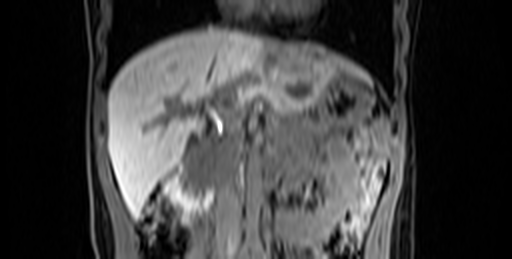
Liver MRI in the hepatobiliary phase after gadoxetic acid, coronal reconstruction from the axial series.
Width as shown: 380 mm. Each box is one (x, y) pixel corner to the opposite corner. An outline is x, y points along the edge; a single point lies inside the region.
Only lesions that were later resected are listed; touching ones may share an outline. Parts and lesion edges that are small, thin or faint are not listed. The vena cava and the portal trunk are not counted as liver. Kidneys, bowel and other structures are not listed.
The liver is seen at outline 177,32 246,32 277,45 321,45 357,61 367,79 339,72 301,112 274,112 274,102 262,92 234,104 244,83 240,76 199,104 173,104 174,113 188,113 195,124 177,164 157,179 135,218 108,148 108,98 120,69 136,53. The spleen lies at (372, 121) to (389, 157). Lesion: (276, 77) to (311, 104), measuring 28 mm on this slice.